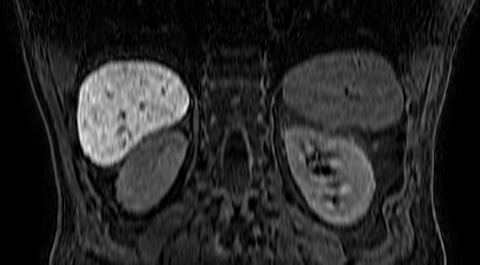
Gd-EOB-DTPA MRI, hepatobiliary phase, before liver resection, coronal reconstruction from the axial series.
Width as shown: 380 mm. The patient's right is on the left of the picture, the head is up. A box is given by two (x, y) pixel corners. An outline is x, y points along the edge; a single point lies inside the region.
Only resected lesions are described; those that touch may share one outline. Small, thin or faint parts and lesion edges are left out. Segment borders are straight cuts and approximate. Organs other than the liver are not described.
Segment VI is seen at outline (80, 96) (188, 96) (189, 100) (183, 115) (175, 123) (168, 125) (167, 128) (146, 133) (135, 145) (125, 151) (119, 161) (110, 163) (109, 166) (100, 166) (85, 153) (79, 138) (77, 111). Segment VII lies at outline (117, 61) (156, 63) (157, 66) (174, 73) (185, 88) (186, 95) (80, 95) (81, 86) (91, 73) (98, 71) (107, 63).
This slice passes through no resected lesion.